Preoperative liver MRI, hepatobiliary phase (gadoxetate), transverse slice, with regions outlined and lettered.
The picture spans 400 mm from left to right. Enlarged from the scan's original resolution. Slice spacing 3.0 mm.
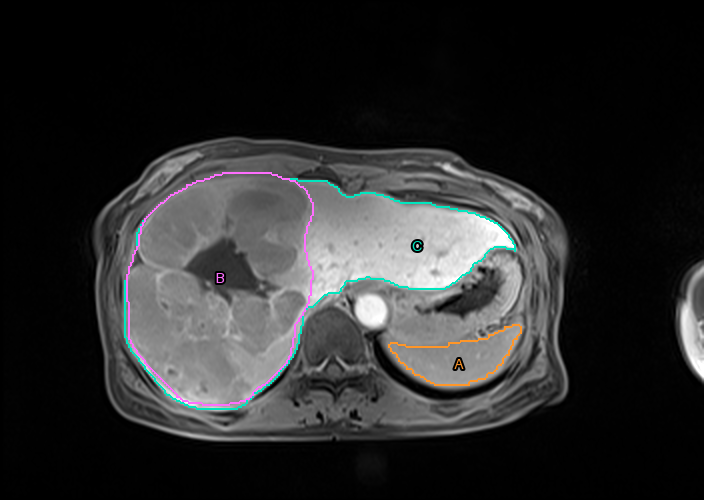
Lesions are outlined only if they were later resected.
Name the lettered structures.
A: spleen
B: liver lesion (later resected)
C: liver